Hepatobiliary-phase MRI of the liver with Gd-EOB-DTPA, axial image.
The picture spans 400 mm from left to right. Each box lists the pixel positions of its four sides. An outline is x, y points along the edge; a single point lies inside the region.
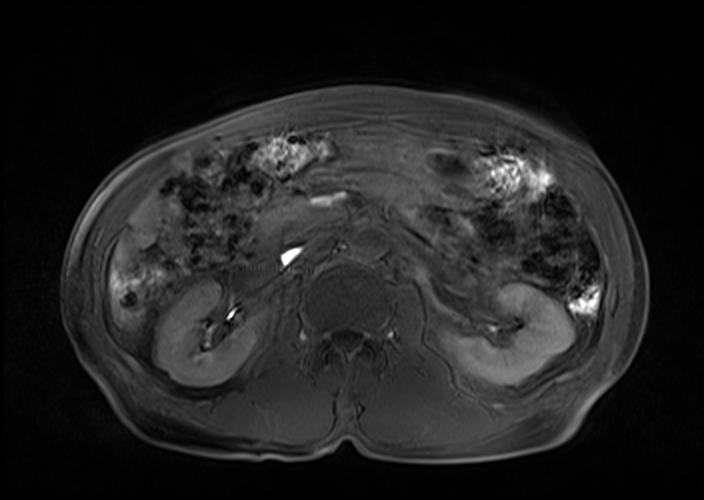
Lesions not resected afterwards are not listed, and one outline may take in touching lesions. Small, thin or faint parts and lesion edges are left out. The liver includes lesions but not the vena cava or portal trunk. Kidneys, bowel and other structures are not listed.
The liver lies at (117, 269). The right paraspinal musculature is seen at outline (286, 366) (293, 366) (306, 378) (313, 378) (326, 368) (339, 374) (339, 387) (333, 394) (331, 406) (331, 425) (323, 435) (301, 441) (270, 441) (232, 435) (216, 427) (212, 416) (222, 402) (243, 396) (252, 386) (271, 378). The left paraspinal musculature occupies outline (362, 368) (369, 368) (380, 380) (393, 376) (398, 368) (409, 368) (447, 388) (454, 396) (471, 398) (481, 404) (489, 412) (491, 423) (471, 437) (447, 443) (410, 445) (376, 439) (362, 425) (364, 404) (356, 389) (356, 376).
This slice passes through no resected lesion.